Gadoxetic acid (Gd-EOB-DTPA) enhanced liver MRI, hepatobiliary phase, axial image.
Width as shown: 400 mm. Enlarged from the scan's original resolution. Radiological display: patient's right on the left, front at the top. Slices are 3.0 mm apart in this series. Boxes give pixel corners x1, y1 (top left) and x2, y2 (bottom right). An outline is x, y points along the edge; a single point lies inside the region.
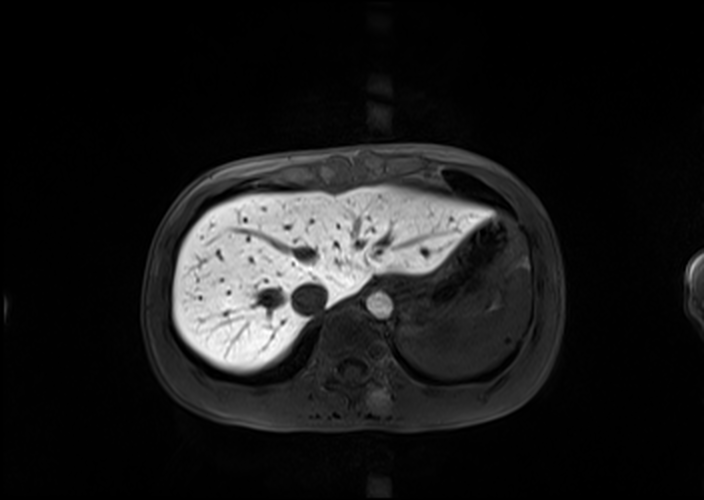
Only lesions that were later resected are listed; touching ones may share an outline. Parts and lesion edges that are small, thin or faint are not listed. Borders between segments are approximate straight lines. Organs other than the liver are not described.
Segment I (caudate lobe): outline 336,266 351,266 367,272 369,277 359,291 328,309 326,307 328,290 323,283 320,283 320,276 326,270. Segment II (left lateral section, superior) occupies outline 378,184 405,186 430,196 441,194 462,202 473,202 491,208 495,217 464,237 447,259 425,273 378,273 368,279 367,271 348,265 352,192. Segment IV (left medial section): outline 314,190 323,190 336,196 342,192 351,192 347,265 330,267 321,275 316,273 282,202 276,195 282,192. Segment VII (right posterior section, superior) occupies outline 174,294 291,298 291,307 300,316 307,316 307,321 303,331 283,353 264,361 259,367 234,371 206,359 186,343 174,321. Segment VIII (right anterior section, superior) lies at outline 248,192 277,196 319,276 319,283 300,285 293,297 174,293 172,262 194,222 226,198.